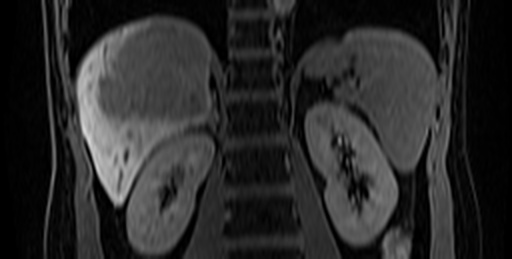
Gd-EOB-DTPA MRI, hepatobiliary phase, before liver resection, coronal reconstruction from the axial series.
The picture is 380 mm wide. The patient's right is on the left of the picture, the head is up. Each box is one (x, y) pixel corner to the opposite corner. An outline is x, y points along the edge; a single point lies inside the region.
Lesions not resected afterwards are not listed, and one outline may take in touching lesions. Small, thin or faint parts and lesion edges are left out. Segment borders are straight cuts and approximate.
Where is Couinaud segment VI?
Outline 80,109 202,109 203,116 197,124 189,124 178,133 170,133 168,137 162,137 151,146 123,201 116,205 98,176 92,150 84,136.
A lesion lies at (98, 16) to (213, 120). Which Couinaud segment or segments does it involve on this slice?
Couinaud segment VII, partly also Couinaud segment VI.
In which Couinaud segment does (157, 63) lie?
Couinaud segment VII.
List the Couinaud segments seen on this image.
Couinaud segments VI and VII.
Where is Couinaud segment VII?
Outline 141,16 186,20 203,33 211,53 209,71 213,74 207,78 211,95 204,109 80,108 78,78 88,53 109,32 115,32 125,24 135,24.
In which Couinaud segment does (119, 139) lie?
Couinaud segment VI.